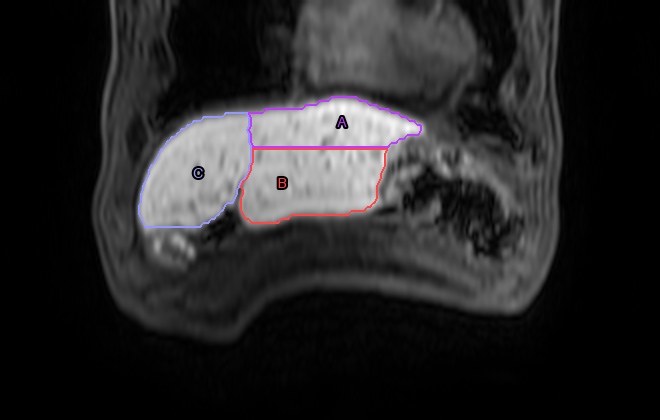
Liver MRI in the hepatobiliary phase after gadoxetic acid, coronal reformatted image, with regions outlined and lettered.
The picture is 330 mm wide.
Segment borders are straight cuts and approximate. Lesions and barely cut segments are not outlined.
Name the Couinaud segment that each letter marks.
A: segment 2
B: segment 3
C: segment 4